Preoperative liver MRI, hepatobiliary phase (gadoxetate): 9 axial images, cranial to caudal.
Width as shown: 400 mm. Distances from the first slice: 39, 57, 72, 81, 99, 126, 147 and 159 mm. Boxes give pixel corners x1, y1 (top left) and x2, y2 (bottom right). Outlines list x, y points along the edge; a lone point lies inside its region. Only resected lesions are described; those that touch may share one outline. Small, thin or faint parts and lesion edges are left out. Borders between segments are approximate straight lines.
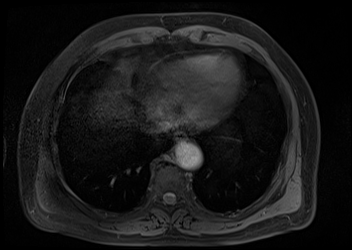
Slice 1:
Seen here: segments IV and VIII.
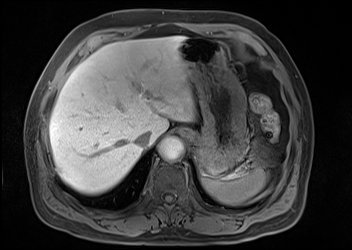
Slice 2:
Seen here: segments I, II, IV, VII and VIII.
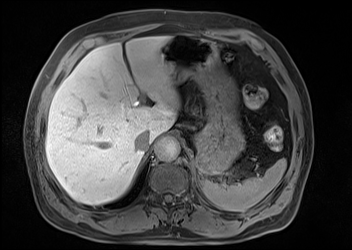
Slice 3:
Seen here: segments I, III, IV, VII and VIII.
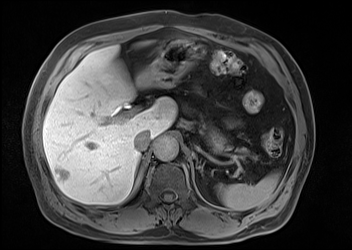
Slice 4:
Seen here: segments I, IV, V and VI. Focal liver lesion at x1=54 y1=165 x2=69 y2=181, lying in segment VI, 21 mm across on this slice, hypointense to the surrounding liver.
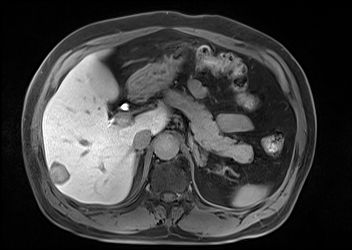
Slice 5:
Seen here: segments I, IV, V and VI. Focal liver lesion at x1=49 y1=161 x2=70 y2=185, in segment VI, 30 mm across on this slice, darker than the surrounding parenchyma.
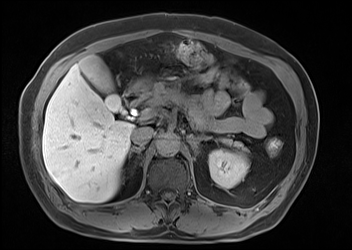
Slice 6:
Seen here: segments V and VI.
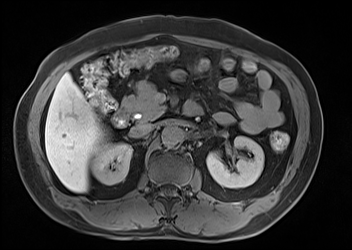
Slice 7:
Seen here: segments V and VI.
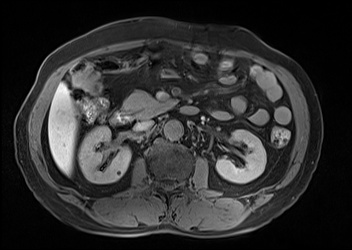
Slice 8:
Seen here: the liver.
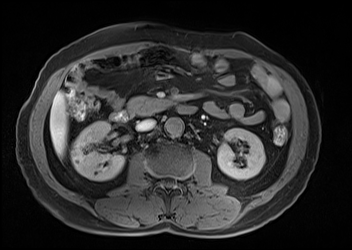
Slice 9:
Seen here: the liver.
Summary: focal liver lesion in segment VI, up to 30 mm across; later resected.